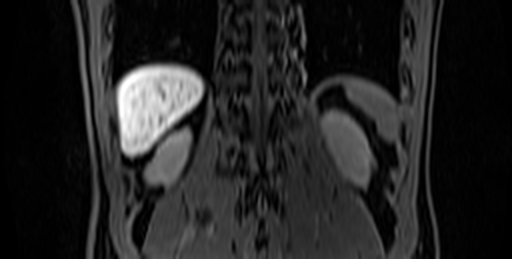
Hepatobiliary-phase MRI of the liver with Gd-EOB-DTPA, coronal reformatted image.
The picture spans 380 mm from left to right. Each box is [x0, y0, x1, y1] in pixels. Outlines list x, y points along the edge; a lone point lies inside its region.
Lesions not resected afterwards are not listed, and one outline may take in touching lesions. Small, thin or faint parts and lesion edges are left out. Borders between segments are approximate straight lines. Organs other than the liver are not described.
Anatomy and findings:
- Segment VI: outline 119,93 201,93 201,95 197,104 193,108 189,108 183,116 179,116 169,128 165,128 151,142 148,149 144,149 142,153 134,153 131,157 129,153 124,152 120,140
- Segment VII: outline 144,65 181,65 183,69 191,69 201,82 201,92 120,92 124,78 134,69 142,69
No resected lesion lies on this slice.